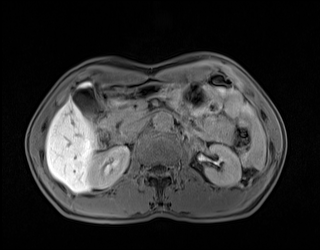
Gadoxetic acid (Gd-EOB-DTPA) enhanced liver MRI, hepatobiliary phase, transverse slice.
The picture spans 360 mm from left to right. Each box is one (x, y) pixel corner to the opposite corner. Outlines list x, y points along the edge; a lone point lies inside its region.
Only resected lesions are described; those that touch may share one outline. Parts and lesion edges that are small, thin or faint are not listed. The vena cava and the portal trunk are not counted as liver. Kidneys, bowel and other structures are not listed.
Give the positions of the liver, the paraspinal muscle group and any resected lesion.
The liver occupies (44, 96) to (96, 194). Right paraspinal muscle group: (75, 183) to (155, 215). The left paraspinal muscle group lies at (165, 181) to (243, 213).
No resected lesion lies on this slice.